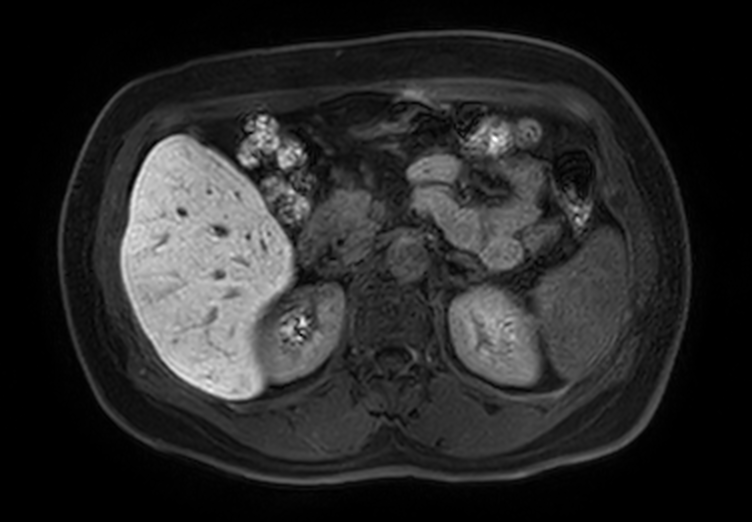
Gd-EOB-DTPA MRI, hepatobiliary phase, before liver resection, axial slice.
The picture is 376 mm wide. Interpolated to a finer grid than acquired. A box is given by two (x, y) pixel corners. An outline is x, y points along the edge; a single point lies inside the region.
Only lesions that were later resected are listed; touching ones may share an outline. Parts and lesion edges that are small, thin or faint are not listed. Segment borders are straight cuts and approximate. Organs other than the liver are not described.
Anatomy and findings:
- Segment V: (192, 214)
- Segment VI: (201, 326)
No resected lesion lies on this slice.